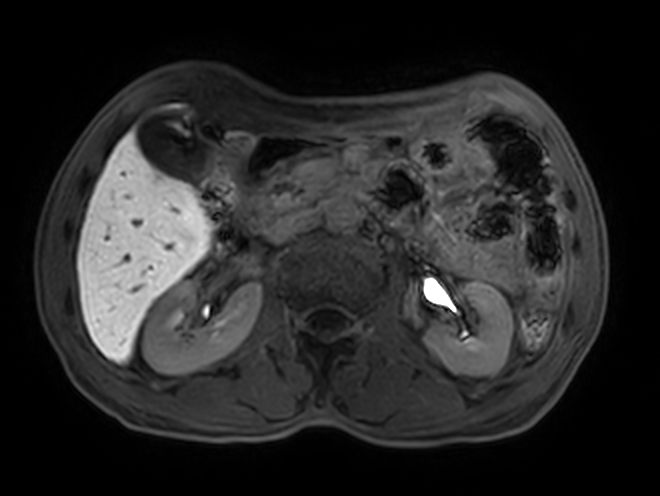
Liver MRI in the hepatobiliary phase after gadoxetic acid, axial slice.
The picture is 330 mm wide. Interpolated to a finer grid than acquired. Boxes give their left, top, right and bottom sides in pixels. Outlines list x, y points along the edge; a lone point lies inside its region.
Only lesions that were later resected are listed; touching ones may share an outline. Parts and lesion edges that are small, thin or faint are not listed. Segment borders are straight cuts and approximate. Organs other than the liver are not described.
Anatomy and findings:
- Segment 5: outline (126, 136) (133, 136) (141, 155) (154, 170) (189, 186) (209, 226) (201, 257) (78, 265) (90, 200) (112, 152)
- Segment 6: outline (176, 258) (199, 259) (151, 300) (135, 330) (129, 355) (121, 361) (108, 357) (92, 339) (82, 313) (78, 266)
No lesion that was later resected is cut by this slice.